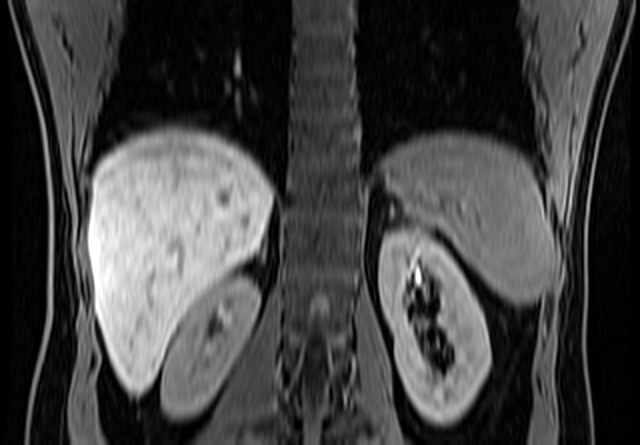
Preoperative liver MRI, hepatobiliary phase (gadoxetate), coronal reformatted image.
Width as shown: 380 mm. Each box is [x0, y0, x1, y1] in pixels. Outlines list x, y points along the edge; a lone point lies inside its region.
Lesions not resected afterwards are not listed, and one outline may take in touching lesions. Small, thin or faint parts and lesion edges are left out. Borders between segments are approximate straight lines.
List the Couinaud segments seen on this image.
Segments VI and VII.
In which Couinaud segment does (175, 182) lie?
Segment VII (right posterior section, superior).
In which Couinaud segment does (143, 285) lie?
Segment VI (right posterior section, inferior).